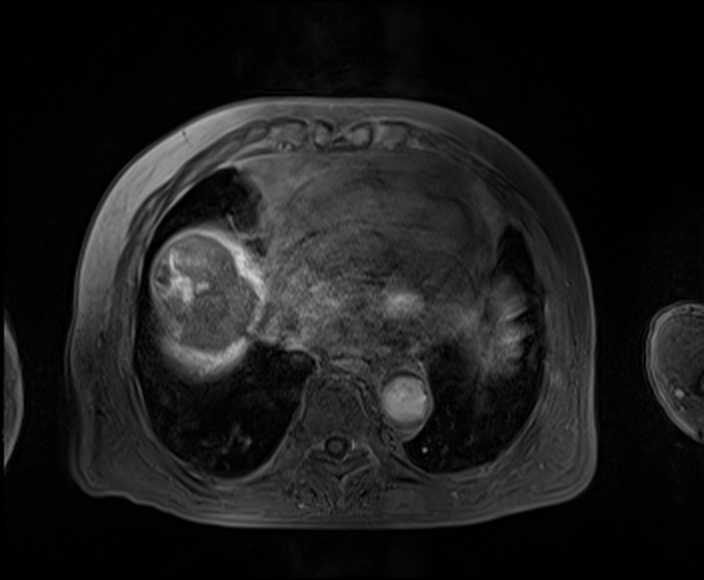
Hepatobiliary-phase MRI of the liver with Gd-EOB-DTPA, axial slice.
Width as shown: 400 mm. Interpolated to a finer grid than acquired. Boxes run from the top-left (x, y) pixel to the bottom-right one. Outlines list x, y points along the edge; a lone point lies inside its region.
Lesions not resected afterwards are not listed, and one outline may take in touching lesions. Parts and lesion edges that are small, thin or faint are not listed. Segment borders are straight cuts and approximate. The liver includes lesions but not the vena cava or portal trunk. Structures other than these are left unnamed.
The liver is seen at (152, 226) to (263, 371). The focal liver lesion lies at (154, 232) to (257, 351), in S8, measuring 70 mm on this slice.